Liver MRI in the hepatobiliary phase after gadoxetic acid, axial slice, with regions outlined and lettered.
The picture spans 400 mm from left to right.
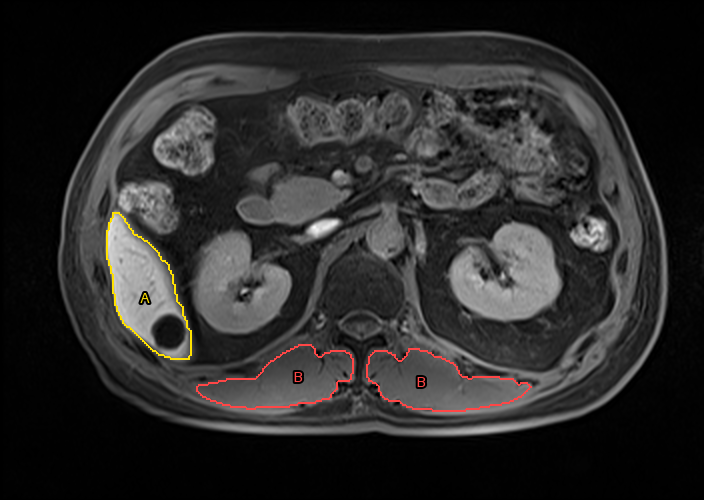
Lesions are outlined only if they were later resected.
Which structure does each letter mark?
A: liver
B: paraspinal muscle group